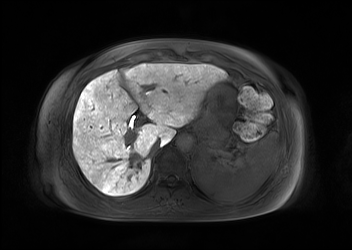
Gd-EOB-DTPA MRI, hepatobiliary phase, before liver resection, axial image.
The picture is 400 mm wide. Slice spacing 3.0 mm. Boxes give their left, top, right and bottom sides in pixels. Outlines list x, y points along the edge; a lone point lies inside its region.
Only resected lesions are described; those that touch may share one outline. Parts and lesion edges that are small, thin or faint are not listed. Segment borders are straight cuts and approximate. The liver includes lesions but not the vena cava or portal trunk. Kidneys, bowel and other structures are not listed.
The liver lies at left=72, top=63, right=228, bottom=195. The spleen lies at outline (270, 133) (276, 134) (276, 153) (273, 156) (273, 162) (267, 177) (254, 191) (238, 199) (228, 199) (203, 183) (200, 175) (211, 168) (222, 168) (229, 172) (234, 172) (242, 167) (247, 161) (248, 152) (254, 149) (261, 139).
This slice passes through no resected lesion.